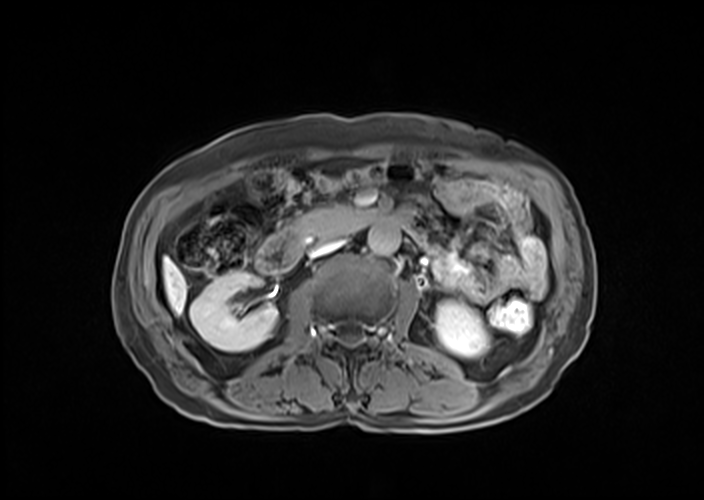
Gadoxetic acid (Gd-EOB-DTPA) enhanced liver MRI, hepatobiliary phase, transverse slice.
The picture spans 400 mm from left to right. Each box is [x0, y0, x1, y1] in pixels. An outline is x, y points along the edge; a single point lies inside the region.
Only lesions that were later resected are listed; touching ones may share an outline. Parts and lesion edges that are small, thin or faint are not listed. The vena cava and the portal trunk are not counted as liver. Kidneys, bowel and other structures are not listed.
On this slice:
- Liver: [164, 254, 185, 311]
- Right paraspinal muscle group (erector spinae): [228, 358, 343, 413]
- Left paraspinal muscle group (erector spinae): [360, 360, 475, 415]
No lesion that was later resected is cut by this slice.